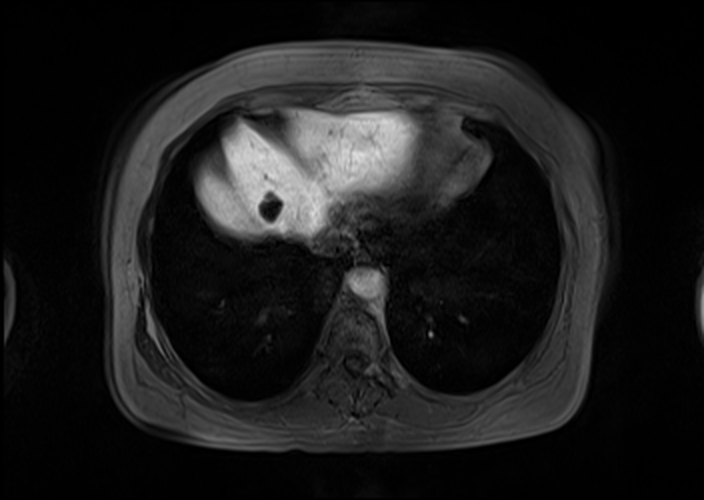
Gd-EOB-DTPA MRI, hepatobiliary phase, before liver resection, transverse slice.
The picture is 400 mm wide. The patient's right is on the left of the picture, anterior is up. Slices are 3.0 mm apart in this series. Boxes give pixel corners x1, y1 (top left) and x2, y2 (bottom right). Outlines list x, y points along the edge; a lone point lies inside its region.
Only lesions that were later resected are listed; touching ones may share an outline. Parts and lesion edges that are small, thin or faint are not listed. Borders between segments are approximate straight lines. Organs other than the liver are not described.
Couinaud segment II lies at (379, 147). Couinaud segment IV: (321, 141). Couinaud segment VIII is seen at (258, 194).
This slice passes through no resected lesion.